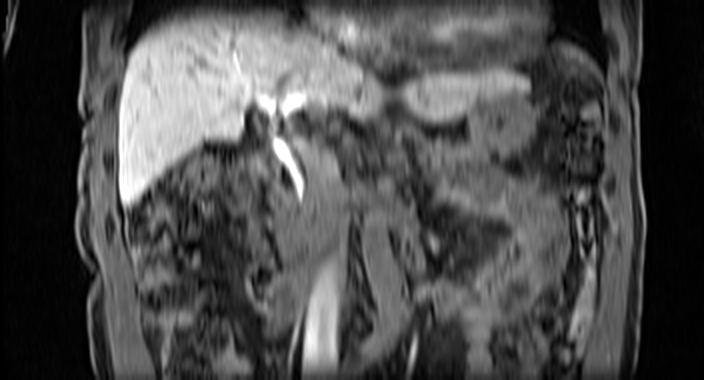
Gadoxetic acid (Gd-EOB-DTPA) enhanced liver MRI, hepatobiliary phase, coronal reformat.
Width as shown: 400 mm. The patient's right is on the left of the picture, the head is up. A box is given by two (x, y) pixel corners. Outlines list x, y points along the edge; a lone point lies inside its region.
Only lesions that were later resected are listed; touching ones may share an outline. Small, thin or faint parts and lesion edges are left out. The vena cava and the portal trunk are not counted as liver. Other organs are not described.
The liver occupies outline (183, 5) (276, 5) (291, 32) (308, 32) (342, 58) (347, 69) (359, 69) (382, 84) (387, 114) (383, 110) (371, 120) (352, 120) (344, 110) (250, 105) (243, 112) (240, 136) (203, 136) (200, 147) (191, 147) (166, 173) (159, 173) (125, 210) (118, 178) (118, 101) (126, 59) (143, 32) (155, 21) (162, 21) (166, 11) (180, 11) and box (402, 69)-(531, 120).